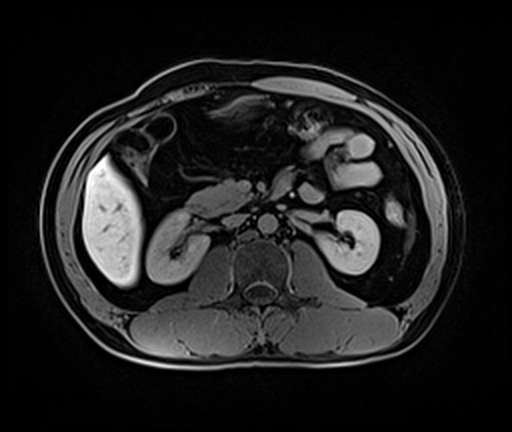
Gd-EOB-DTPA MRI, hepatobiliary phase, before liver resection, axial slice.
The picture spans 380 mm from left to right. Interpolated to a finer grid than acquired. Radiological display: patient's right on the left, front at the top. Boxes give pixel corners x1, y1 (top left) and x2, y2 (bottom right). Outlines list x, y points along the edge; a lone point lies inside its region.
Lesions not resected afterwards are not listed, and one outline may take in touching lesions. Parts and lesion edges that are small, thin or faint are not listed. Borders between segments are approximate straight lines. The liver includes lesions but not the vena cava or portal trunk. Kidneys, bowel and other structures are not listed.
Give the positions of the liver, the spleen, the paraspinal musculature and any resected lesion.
Liver: x1=82 y1=158 x2=141 y2=285. The spleen is seen at x1=404 y1=206 x2=415 y2=253. Right paraspinal musculature: x1=130 y1=310 x2=257 y2=355. The left paraspinal musculature lies at x1=266 y1=310 x2=397 y2=353.
No lesion that was later resected is cut by this slice.